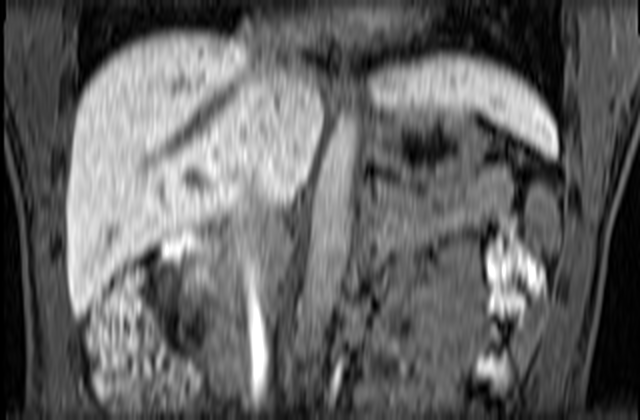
Liver MRI in the hepatobiliary phase after gadoxetic acid, coronal reformatted image.
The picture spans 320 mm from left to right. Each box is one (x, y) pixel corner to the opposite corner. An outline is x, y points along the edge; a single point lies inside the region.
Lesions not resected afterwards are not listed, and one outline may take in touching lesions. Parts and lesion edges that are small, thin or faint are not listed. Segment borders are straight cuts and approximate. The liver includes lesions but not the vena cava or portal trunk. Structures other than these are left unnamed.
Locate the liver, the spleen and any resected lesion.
The liver is seen at outline 149,35 214,35 217,42 236,42 245,57 245,82 264,84 267,91 281,77 304,77 321,99 321,131 307,180 294,195 275,202 254,174 237,167 227,176 228,202 178,230 163,230 132,258 123,258 77,314 68,278 76,120 84,92 104,64 and outline 445,56 494,63 497,70 508,70 534,91 555,127 555,159 510,125 499,125 486,111 471,111 468,104 460,111 389,111 386,104 376,103 374,85 383,70 442,63. The spleen occupies outline 535,182 540,182 543,189 553,190 553,201 557,204 555,215 559,225 556,251 541,251 538,244 532,243 532,225 528,222 528,218.
No lesion that was later resected is cut by this slice.